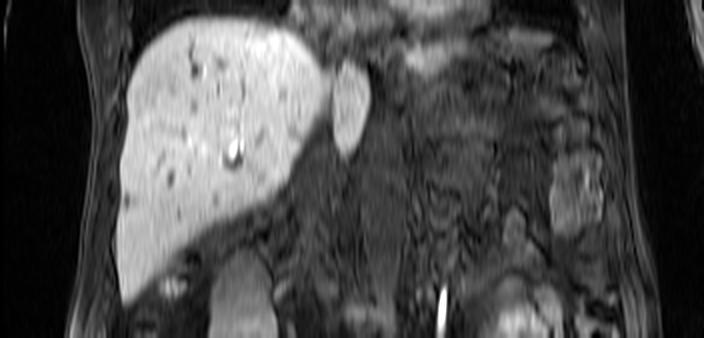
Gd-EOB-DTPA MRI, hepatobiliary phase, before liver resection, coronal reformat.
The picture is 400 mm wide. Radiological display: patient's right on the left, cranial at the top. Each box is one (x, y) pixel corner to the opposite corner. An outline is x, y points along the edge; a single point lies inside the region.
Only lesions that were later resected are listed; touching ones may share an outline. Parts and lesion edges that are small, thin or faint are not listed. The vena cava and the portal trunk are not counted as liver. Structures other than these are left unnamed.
The liver occupies box (116, 11) to (369, 305) and point (432, 58).